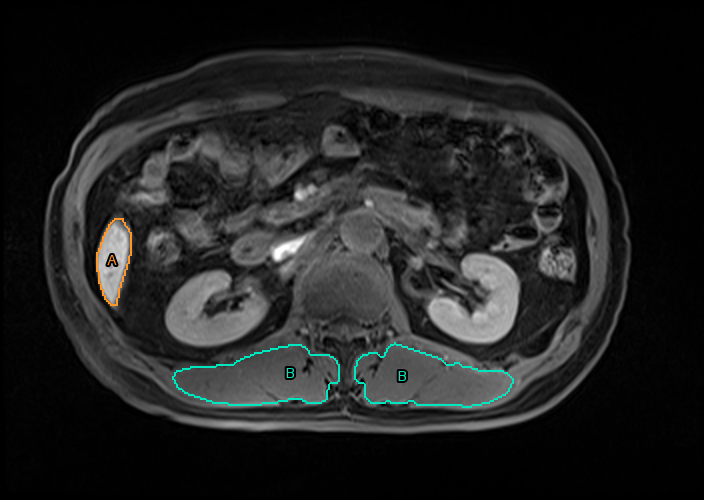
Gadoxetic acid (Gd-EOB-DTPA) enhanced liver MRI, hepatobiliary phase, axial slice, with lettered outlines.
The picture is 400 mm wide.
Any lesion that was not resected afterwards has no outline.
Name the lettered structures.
A: liver
B: back muscle group (paraspinal)